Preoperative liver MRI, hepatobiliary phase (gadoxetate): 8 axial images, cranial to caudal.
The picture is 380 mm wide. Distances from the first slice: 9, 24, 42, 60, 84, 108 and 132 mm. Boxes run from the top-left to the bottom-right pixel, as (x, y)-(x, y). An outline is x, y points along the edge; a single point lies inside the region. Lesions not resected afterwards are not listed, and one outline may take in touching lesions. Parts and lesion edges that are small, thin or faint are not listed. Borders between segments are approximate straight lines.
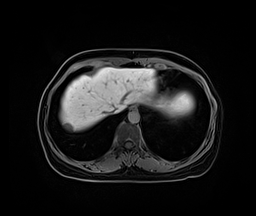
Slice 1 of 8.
Cuts segments I, II, IV, VII and VIII. Hepatic lesion at (63, 123)-(73, 131), in segment VII, longest diameter 17 mm here, darker than the surrounding parenchyma.
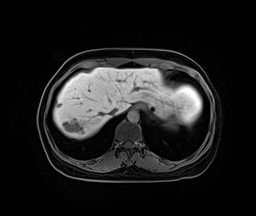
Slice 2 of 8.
Cuts segments I, II, IV, VII and VIII. Hepatic lesion at (62, 118)-(85, 134), in segment VII, measuring 39 mm on this slice, hypointense relative to the liver.
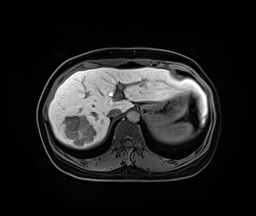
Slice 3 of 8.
Cuts segments I, III, IV, VII and VIII. Hepatic lesion at (63, 115)-(96, 146), lying in segment VII, longest diameter 55 mm here, hypointense to the surrounding liver.
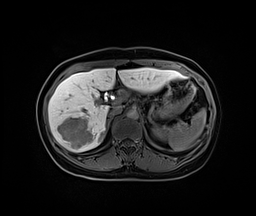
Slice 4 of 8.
Cuts segments III, IV, V and VI. Hepatic lesion at (57, 116)-(104, 149), in segment VI, measuring 72 mm on this slice, darker than the surrounding parenchyma.
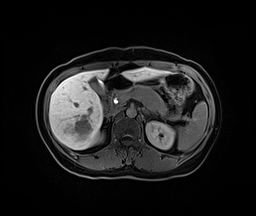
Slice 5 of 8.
Cuts segments III, IV, V and VI. Hepatic lesion at (63, 115)-(93, 140), located in segment VI, longest diameter 47 mm here, hypointense to the surrounding liver.
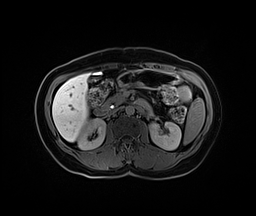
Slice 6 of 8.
Cuts segments V and VI.
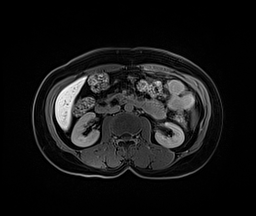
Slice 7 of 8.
Cuts the liver.
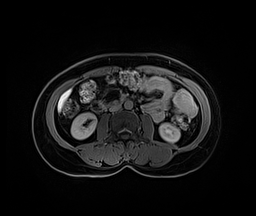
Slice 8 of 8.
Cuts the liver.
Summary: hepatic lesion in segments VI and VII, up to 72 mm across; later resected.